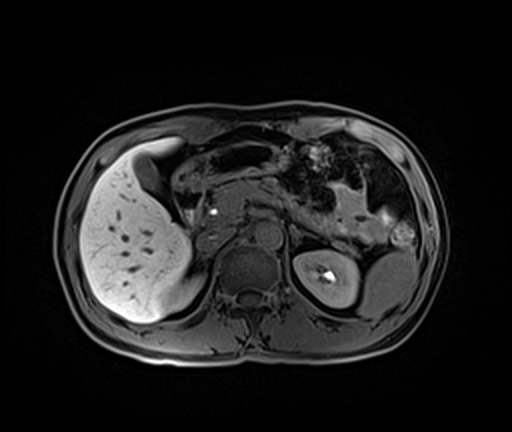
Preoperative liver MRI, hepatobiliary phase (gadoxetate), axial image.
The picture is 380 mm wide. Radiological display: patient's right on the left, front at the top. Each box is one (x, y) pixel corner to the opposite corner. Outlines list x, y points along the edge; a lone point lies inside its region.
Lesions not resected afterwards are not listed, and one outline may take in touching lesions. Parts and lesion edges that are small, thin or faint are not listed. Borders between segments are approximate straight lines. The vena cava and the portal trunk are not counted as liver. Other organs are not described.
The liver lies at (80, 138) to (189, 323). The spleen is seen at (358, 252) to (413, 315). The right back muscle group (paraspinal) is seen at (144, 316) to (247, 351). The left back muscle group (paraspinal) is seen at (260, 312) to (369, 349).